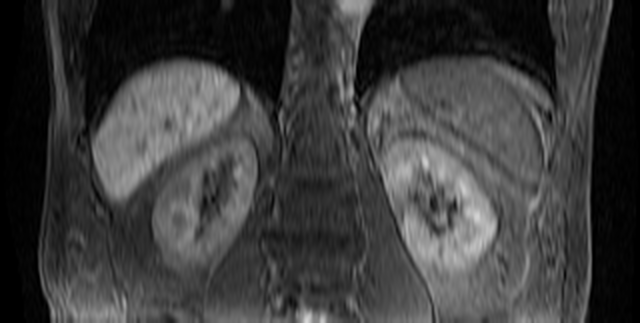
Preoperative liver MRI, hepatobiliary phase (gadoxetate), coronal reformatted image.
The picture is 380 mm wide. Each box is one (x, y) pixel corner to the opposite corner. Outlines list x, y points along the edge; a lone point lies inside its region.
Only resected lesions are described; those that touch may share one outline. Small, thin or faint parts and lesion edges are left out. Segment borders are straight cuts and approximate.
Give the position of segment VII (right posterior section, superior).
Outline 160,61 207,61 209,66 217,66 239,87 235,104 114,105 118,92 127,81 138,71 158,66.
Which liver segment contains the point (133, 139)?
Segment VI (right posterior section, inferior).
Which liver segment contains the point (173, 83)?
Segment VII (right posterior section, superior).
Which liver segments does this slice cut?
Segments VI and VII.